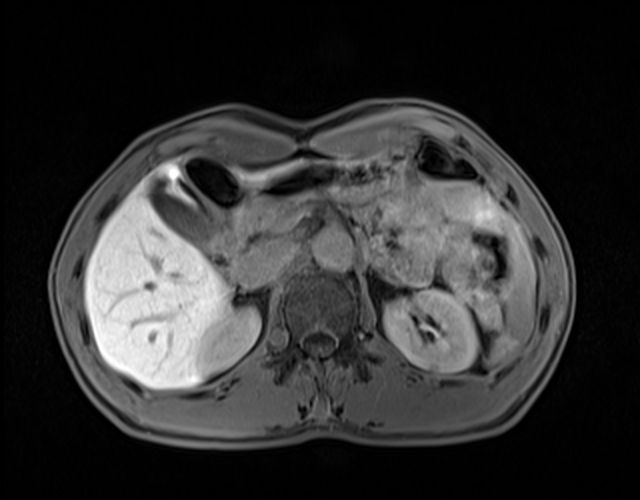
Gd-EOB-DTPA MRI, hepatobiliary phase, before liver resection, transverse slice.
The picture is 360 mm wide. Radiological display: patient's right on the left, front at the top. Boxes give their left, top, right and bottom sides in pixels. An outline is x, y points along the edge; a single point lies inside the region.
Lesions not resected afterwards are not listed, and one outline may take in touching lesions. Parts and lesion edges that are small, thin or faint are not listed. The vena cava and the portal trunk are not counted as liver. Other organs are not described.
On this slice:
- Liver: box left=84, top=176, right=233, bottom=389 and outline (298, 158) (303, 158) (305, 160) (305, 163) (301, 167) (298, 167) (297, 169) (290, 171) (287, 175) (264, 185) (261, 189) (248, 189) (247, 187) (244, 187) (232, 175) (232, 172) (228, 171) (230, 166) (239, 166) (248, 172) (253, 172) (258, 168) (271, 168) (272, 166) (277, 166) (278, 164) (289, 162) (290, 160) (297, 160)
- Spleen: left=508, top=288, right=533, bottom=339
- Right back muscle group (paraspinal): left=148, top=372, right=313, bottom=435
- Left back muscle group (paraspinal): left=326, top=366, right=487, bottom=427